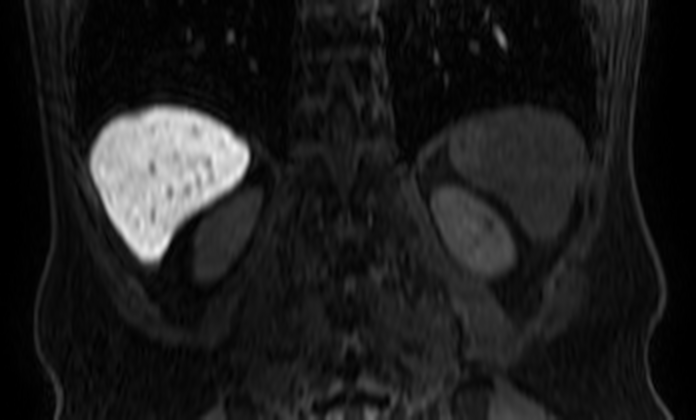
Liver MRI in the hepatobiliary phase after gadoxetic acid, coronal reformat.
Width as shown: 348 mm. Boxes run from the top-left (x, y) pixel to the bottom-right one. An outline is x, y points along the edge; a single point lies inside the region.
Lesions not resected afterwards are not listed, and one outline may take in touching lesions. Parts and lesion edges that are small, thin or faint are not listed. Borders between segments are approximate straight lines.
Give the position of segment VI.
Outline 96,148 247,148 253,158 240,183 226,195 213,195 214,203 197,207 169,233 173,238 161,253 161,266 145,267 126,250 116,221 100,202 102,189 90,170 90,153.
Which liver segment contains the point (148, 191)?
Segment VI.
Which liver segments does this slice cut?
Segments VI and VII.
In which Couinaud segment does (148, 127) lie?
Segment VII.